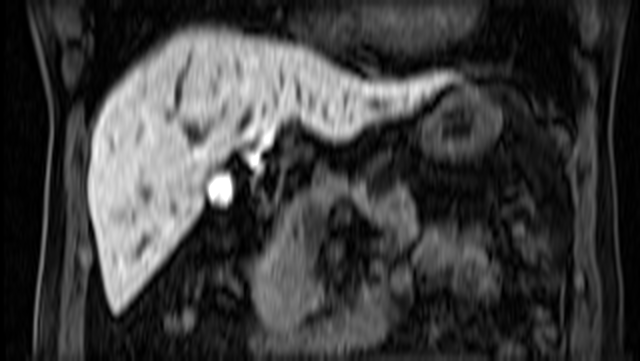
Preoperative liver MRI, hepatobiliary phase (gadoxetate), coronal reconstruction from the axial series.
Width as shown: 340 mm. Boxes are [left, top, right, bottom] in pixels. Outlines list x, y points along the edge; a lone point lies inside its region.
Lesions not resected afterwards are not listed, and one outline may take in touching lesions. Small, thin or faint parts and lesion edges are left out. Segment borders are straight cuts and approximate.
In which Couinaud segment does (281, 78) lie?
Segment 4.
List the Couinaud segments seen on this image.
Segments 2, 3, 4, 5 and 8.